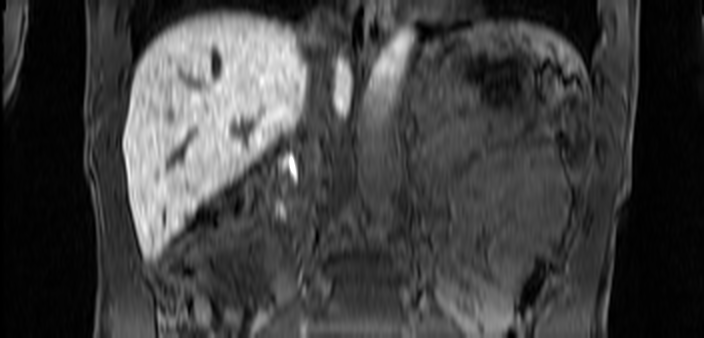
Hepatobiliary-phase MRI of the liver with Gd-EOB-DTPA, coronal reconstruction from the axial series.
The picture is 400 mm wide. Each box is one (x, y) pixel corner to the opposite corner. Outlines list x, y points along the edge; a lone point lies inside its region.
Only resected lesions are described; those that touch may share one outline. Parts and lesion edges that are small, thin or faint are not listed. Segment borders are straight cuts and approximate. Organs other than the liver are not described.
Segment I lies at (332, 48) to (353, 115). Segment V is seen at outline 182,132 287,135 199,205 156,263 145,263 142,249 155,238 170,236 172,217 188,199 186,154 180,151 186,143 178,141. Segment VI occupies outline 123,132 181,132 177,141 185,143 179,151 185,154 183,188 187,191 187,199 179,202 177,215 171,217 169,236 155,237 148,247 138,246 134,230 122,151. Segment VII is seen at outline 127,116 138,116 140,121 170,121 171,125 165,131 124,131. Segment VIII is seen at (128, 11) to (309, 131).
This slice passes through no resected lesion.